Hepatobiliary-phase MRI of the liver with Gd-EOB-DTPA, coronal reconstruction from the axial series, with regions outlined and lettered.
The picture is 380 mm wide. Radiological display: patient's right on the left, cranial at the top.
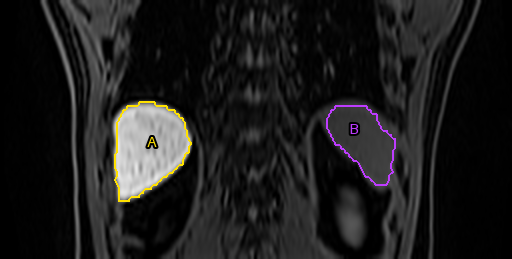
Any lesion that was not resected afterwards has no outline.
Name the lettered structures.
A: liver
B: spleen